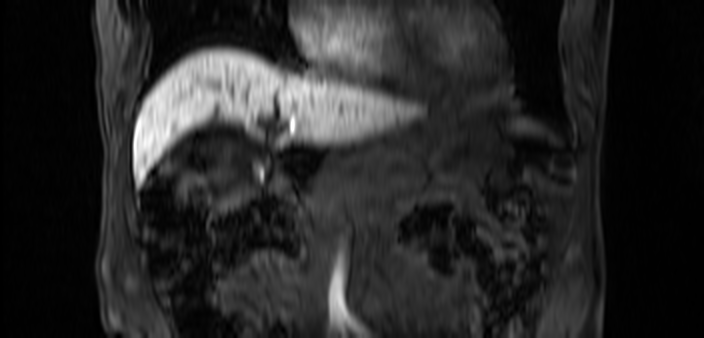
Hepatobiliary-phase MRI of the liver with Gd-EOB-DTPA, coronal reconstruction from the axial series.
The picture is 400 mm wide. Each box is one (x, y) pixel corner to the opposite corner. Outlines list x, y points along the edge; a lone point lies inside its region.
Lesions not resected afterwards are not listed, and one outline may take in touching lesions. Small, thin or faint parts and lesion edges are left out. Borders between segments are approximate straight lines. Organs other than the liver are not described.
Segment II (left lateral section, superior) occupies outline 305,79 328,79 331,85 359,85 361,90 380,90 383,95 398,95 401,100 420,100 423,120 409,120 406,126 295,126 292,117 302,104. Segment III (left lateral section, inferior): outline 293,126 295,127 391,127 391,130 390,131 375,131 372,136 367,136 365,138 364,142 277,142 276,141 276,138 280,135 281,132 288,132 290,130 290,128. Segment IV (left medial section) lies at outline 212,48 239,48 241,53 256,53 259,58 276,63 281,74 296,74 302,79 301,104 291,120 261,120 258,136 247,136 242,126 211,126. Segment V (right anterior section, inferior) is seen at outline 132,143 169,143 169,146 163,149 163,157 158,163 151,165 140,184 136,183. Segment VIII (right anterior section, superior) occupies outline 198,48 211,48 213,54 209,125 191,126 174,142 132,142 146,96 163,74 181,58 196,53.
No lesion that was later resected is cut by this slice.